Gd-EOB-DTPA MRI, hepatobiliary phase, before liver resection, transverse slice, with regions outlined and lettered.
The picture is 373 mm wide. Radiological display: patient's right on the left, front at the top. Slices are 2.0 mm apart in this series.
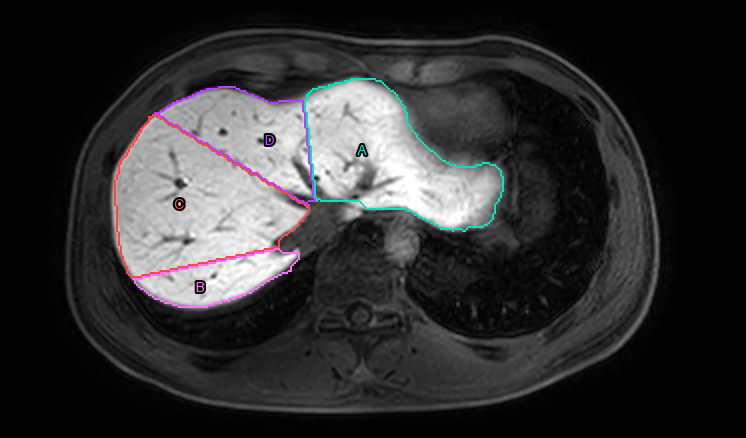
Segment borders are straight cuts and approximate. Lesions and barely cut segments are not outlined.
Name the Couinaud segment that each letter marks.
A: segment II
B: segment VII
C: segment VIII
D: segment IV